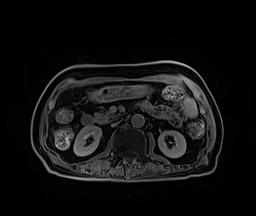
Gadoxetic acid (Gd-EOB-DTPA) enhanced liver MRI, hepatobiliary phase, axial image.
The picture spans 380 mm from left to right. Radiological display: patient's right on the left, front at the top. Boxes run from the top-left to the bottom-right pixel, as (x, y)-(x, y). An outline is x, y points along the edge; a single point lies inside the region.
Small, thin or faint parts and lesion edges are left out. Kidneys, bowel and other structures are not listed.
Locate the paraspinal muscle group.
The right paraspinal muscle group lies at (76, 159)-(123, 175). The left paraspinal muscle group occupies (131, 162)-(179, 175).